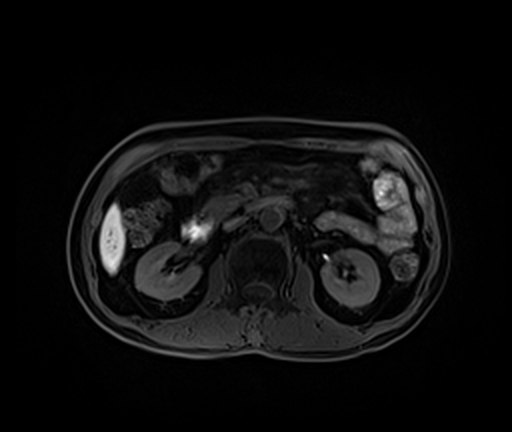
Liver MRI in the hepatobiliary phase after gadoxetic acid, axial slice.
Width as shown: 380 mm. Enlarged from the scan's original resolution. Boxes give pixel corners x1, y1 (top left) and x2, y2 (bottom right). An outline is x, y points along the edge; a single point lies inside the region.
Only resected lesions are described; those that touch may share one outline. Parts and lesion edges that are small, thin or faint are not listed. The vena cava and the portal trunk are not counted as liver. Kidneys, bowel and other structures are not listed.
The liver lies at outline 112,206 117,206 119,210 119,221 123,230 123,251 115,271 108,271 102,261 100,234 104,218. The right back muscle group (paraspinal) lies at outline 218,308 227,308 228,314 243,316 247,320 249,331 243,336 241,345 178,345 156,337 158,328 171,328 193,322 208,310. Left back muscle group (paraspinal): outline 268,312 273,312 274,320 288,312 315,316 330,326 355,334 357,341 343,347 274,347 264,339 264,318.